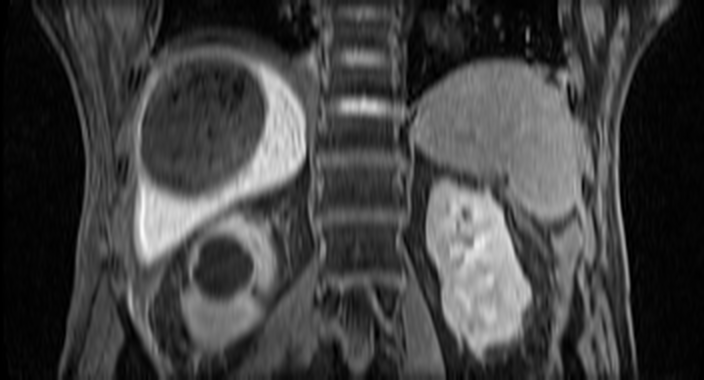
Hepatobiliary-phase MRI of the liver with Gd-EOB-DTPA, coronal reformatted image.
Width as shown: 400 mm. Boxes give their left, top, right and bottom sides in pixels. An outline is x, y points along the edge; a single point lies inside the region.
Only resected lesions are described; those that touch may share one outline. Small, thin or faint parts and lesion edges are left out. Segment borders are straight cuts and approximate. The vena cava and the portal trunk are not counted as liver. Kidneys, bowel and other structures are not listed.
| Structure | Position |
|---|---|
| liver | outline (174, 48) (223, 48) (225, 53) (266, 58) (271, 72) (295, 96) (303, 117) (305, 146) (301, 162) (289, 178) (268, 189) (241, 194) (224, 210) (207, 215) (160, 258) (137, 258) (140, 170) (136, 133) (142, 120) (142, 96) (148, 88) (144, 80) (156, 67) (156, 59) (166, 58) |
| spleen | outline (479, 63) (520, 63) (559, 106) (571, 138) (571, 193) (563, 215) (543, 221) (508, 193) (512, 186) (504, 173) (449, 168) (420, 146) (418, 128) (430, 96) (451, 74) |
| liver lesion | outline (174, 48) (205, 48) (252, 63) (269, 101) (265, 135) (249, 172) (239, 173) (236, 184) (208, 200) (149, 194) (138, 167) (138, 122) (150, 88) (144, 80) (166, 67) (160, 59); lying in segment VII, extending into segment VI; 94 mm across on this slice; hypointense to the surrounding liver |